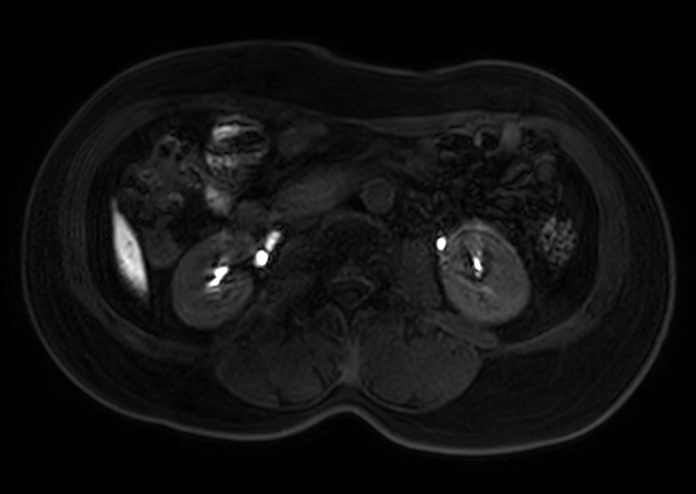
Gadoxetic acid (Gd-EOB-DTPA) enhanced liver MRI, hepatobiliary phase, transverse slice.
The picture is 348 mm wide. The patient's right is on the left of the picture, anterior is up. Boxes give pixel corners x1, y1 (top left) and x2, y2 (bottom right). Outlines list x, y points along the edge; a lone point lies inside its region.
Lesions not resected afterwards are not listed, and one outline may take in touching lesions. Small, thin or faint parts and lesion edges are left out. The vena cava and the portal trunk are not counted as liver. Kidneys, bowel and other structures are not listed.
Liver: outline 114,210 119,214 120,218 125,220 127,227 131,230 133,237 137,240 141,248 141,259 139,263 141,264 141,271 145,274 145,283 143,284 145,299 136,295 128,287 116,263 116,256 114,255. The right back muscle group (paraspinal) lies at outline 272,316 285,322 285,337 290,342 311,328 339,346 339,371 325,391 307,401 258,407 236,397 220,381 216,360 232,344 259,332 264,320. The left back muscle group (paraspinal) is seen at outline 374,322 384,326 425,322 440,334 469,346 475,352 479,371 463,389 437,405 404,407 384,401 364,379 364,340.